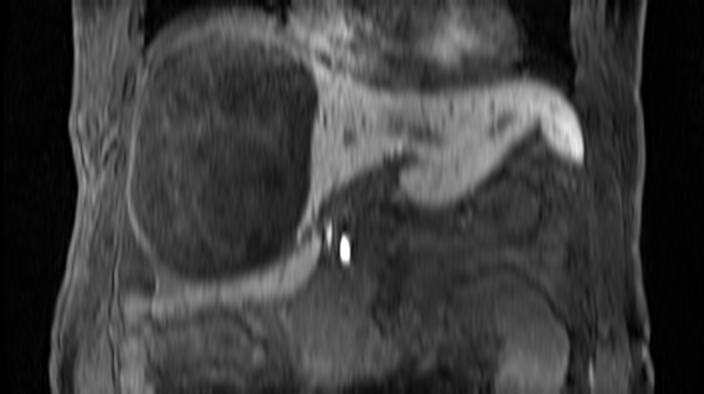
Gadoxetic acid (Gd-EOB-DTPA) enhanced liver MRI, hepatobiliary phase, coronal reformatted image.
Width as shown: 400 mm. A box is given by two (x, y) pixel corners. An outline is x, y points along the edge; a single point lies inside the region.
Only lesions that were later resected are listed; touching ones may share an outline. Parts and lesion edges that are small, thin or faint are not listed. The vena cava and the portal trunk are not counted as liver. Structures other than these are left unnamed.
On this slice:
- Liver: outline (195, 6) (260, 6) (321, 68) (373, 92) (556, 86) (577, 112) (583, 164) (551, 153) (535, 128) (456, 208) (413, 208) (392, 195) (406, 155) (389, 153) (323, 198) (321, 257) (284, 301) (153, 313) (154, 272) (126, 195) (130, 124) (152, 38)
- Liver lesion: outline (197, 37) (272, 37) (277, 49) (305, 56) (319, 87) (313, 189) (295, 250) (268, 276) (249, 276) (234, 288) (159, 294) (128, 189) (132, 136) (154, 56); longest diameter 159 mm here; hypointense relative to the liver